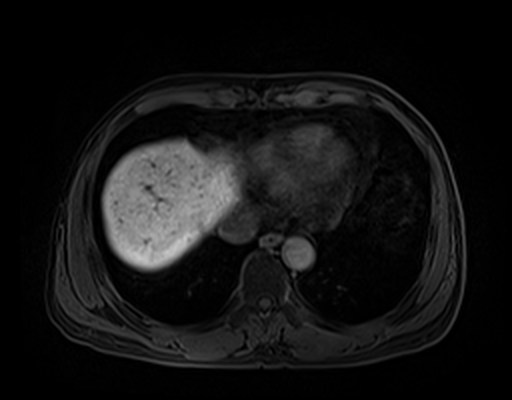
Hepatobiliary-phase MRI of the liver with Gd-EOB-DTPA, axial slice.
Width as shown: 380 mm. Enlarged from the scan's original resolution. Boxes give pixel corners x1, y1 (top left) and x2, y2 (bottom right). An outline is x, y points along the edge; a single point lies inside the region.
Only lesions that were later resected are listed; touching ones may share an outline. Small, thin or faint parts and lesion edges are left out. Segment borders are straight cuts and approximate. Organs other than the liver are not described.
Anatomy and findings:
- Segment II (left lateral section, superior): outline 198,150 204,154 217,154 218,156 227,154 231,158 235,177 237,178 237,191 239,192 235,203 228,205
- Segment IV (left medial section): outline 166,140 185,140 201,154 229,206 221,217 208,213 177,193 120,163 120,160 132,150
- Segment VII (right posterior section, superior): outline 190,240 195,241 179,257 176,257 171,263 155,269 144,269 132,265 123,257 120,257 118,253 120,250 129,250 130,248 175,244 176,242 189,242
- Segment VIII (right anterior section, superior): outline 118,164 131,168 217,219 197,239 116,251 106,233 102,196 106,182